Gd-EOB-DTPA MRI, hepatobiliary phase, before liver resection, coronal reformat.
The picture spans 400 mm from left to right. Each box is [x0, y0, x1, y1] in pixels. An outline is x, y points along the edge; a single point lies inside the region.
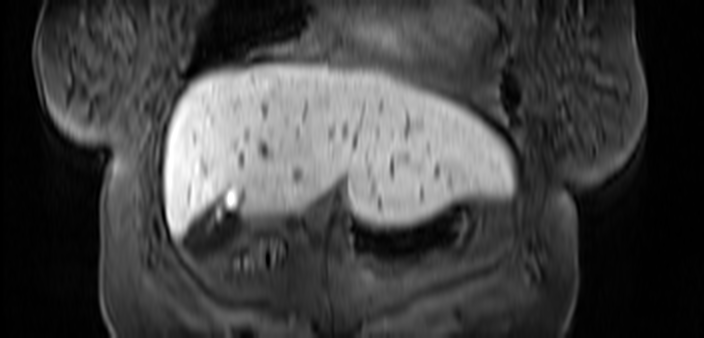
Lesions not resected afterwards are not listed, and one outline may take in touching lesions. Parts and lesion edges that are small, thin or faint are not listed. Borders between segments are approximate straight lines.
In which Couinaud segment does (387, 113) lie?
Segment II.
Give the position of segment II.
Outline 368,74 398,79 405,90 428,90 431,95 444,95 447,100 454,100 457,106 468,106 475,116 482,116 491,127 496,127 507,142 348,142 348,122 360,104.
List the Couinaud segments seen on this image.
Segments II, III, IV, V and VIII.